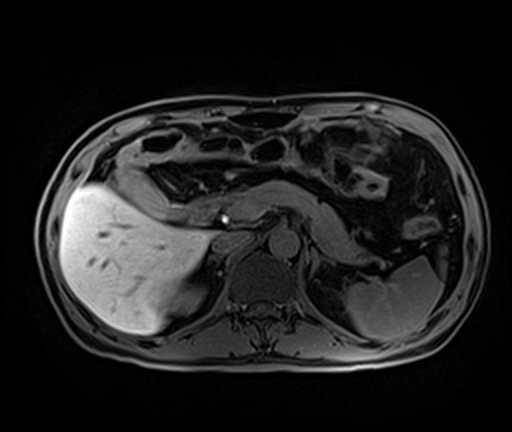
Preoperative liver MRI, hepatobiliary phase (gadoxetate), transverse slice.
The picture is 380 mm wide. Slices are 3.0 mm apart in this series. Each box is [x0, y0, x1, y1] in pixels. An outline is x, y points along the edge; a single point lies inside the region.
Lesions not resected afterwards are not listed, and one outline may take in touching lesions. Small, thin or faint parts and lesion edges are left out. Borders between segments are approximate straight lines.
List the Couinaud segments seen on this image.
Segments V and VI.
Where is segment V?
Outline 86,186 103,186 126,204 166,226 207,232 209,241 201,257 178,259 66,281 60,261 64,212 72,194 78,188.
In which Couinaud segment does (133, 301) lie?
Segment VI.
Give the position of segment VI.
Outline 190,258 199,259 175,284 165,300 163,323 153,333 130,333 112,327 98,317 74,293 68,283 68,280.